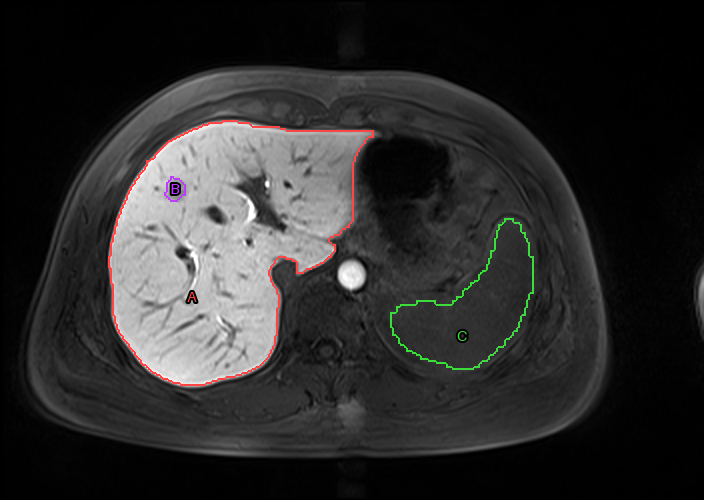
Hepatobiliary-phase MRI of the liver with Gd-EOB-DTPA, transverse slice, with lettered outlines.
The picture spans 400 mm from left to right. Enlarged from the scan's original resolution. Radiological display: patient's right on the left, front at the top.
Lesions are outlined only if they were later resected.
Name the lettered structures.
A: liver
B: hepatic lesion (later resected)
C: spleen